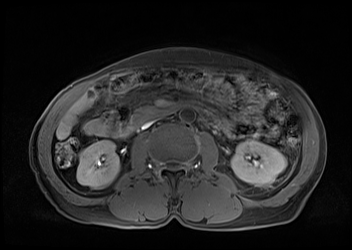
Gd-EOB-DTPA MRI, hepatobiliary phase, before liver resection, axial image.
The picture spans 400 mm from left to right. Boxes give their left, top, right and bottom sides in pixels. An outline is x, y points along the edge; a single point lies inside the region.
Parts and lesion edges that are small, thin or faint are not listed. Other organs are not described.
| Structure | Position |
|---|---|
| right back muscle group (paraspinal) | outline (139, 181) (145, 181) (149, 187) (154, 187) (158, 181) (162, 181) (167, 185) (167, 204) (166, 213) (164, 215) (158, 218) (145, 217) (142, 220) (139, 218) (127, 220) (118, 216) (111, 210) (113, 199) |
| left back muscle group (paraspinal) | outline (184, 181) (190, 182) (193, 188) (197, 188) (204, 181) (227, 191) (241, 204) (239, 213) (232, 219) (214, 223) (211, 223) (205, 217) (202, 217) (200, 220) (186, 217) (182, 210) (183, 202) (180, 193) (180, 184) |